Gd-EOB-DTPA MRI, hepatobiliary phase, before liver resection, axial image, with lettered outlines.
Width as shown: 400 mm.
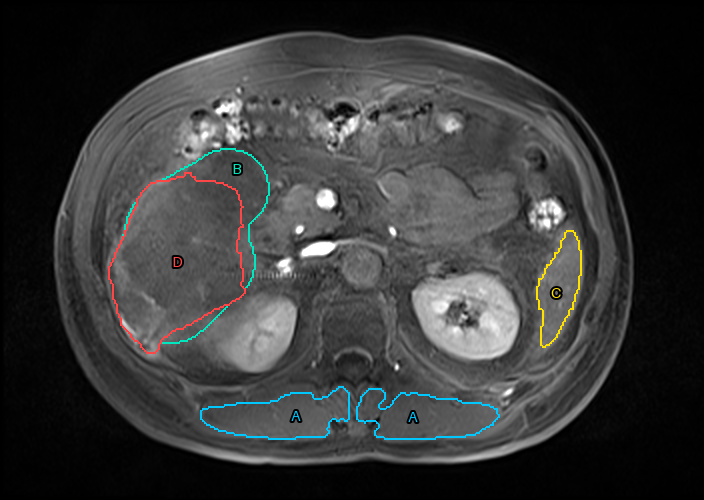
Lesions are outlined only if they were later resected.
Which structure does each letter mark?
A: back muscle group (paraspinal)
B: liver
C: spleen
D: hepatic lesion (later resected)